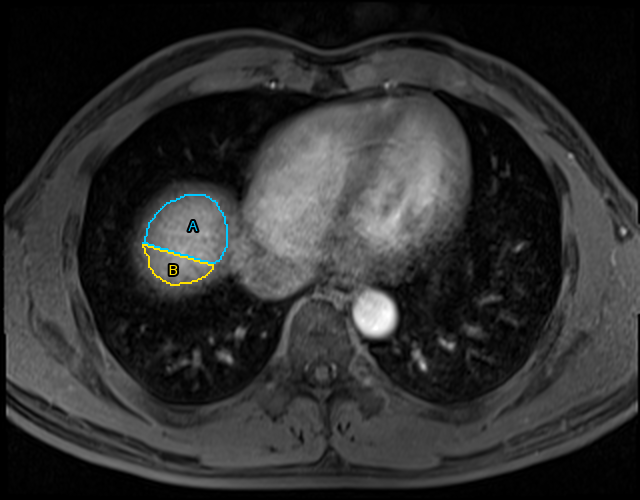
Liver MRI in the hepatobiliary phase after gadoxetic acid, transverse slice, with lettered outlines.
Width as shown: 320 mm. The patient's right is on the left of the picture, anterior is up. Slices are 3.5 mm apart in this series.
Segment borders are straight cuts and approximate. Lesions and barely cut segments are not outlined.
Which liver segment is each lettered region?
A: Couinaud segment VIII
B: Couinaud segment VII